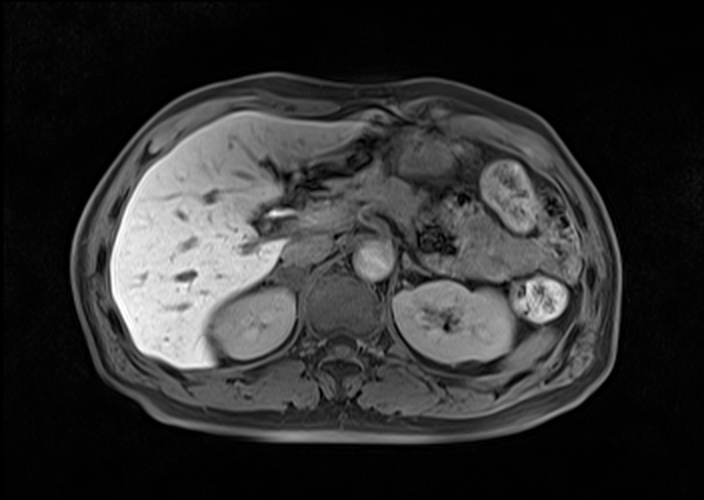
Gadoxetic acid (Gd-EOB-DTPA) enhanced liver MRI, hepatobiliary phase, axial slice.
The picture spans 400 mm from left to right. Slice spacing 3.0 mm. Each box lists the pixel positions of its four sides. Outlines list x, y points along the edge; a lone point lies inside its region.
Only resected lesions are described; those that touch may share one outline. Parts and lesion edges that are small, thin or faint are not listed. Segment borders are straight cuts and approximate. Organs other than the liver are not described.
On this slice:
- S3: (300, 139)
- S4: (238, 153)
- S5: (176, 222)
- S6: (167, 319)